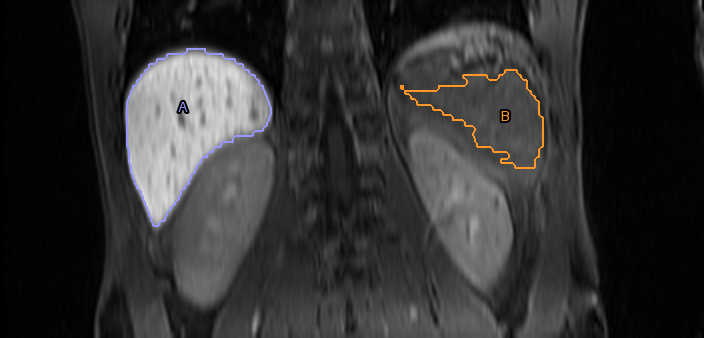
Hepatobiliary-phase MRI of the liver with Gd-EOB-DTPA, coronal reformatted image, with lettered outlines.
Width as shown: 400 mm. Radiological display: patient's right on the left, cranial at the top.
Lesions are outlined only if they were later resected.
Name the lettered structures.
A: liver
B: spleen